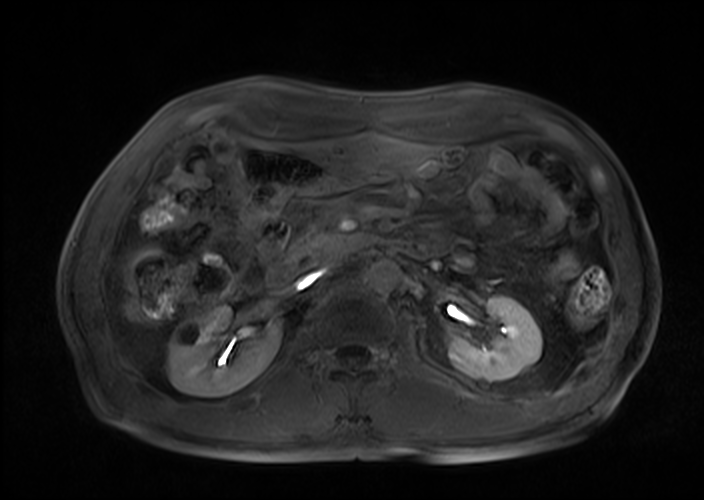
Gd-EOB-DTPA MRI, hepatobiliary phase, before liver resection, axial slice.
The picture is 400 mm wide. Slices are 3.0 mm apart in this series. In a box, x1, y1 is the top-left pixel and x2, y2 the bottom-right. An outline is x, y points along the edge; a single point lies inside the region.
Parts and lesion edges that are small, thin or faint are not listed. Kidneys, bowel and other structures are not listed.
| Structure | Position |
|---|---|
| right back muscle group (paraspinal) | (298, 406) |
| left back muscle group (paraspinal) | (408, 405) |